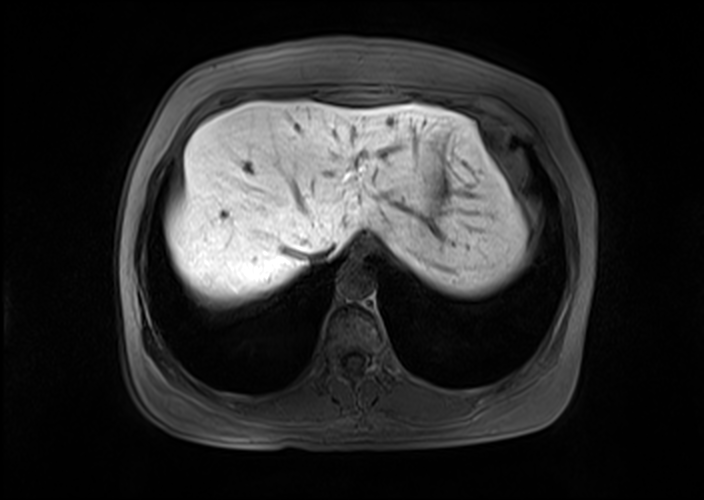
Gd-EOB-DTPA MRI, hepatobiliary phase, before liver resection, axial slice.
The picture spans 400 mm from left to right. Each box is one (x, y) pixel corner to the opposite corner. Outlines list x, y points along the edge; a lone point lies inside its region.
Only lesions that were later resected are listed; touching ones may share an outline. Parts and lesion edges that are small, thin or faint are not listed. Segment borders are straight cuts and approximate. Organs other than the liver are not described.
On this slice:
- Segment II (left lateral section, superior): outline 406,104 425,104 469,118 477,128 479,141 511,184 527,230 527,253 503,281 487,289 458,291 446,287 408,265 383,233 367,227 352,229 350,233 356,112
- Segment IV (left medial section): outline 262,102 319,104 332,110 355,112 349,233 340,231 337,239 330,241 327,247 250,109 252,104
- Segment VII (right posterior section, superior): outline 164,214 297,256 303,260 303,267 269,289 247,297 218,299 196,289 180,275 164,233
- Segment VIII (right anterior section, superior): outline 242,106 249,106 255,116 327,249 306,253 305,259 300,259 297,255 164,213 182,187 180,156 190,136 202,124
No resected lesion lies on this slice.